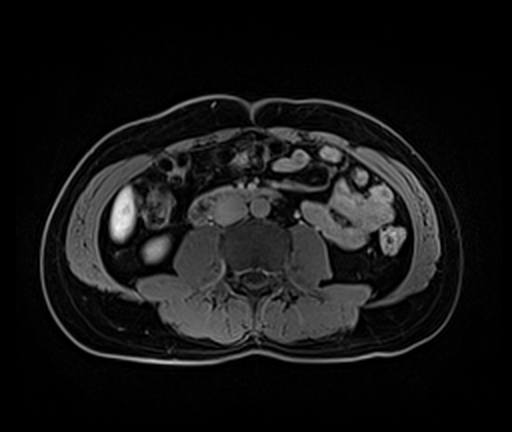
Preoperative liver MRI, hepatobiliary phase (gadoxetate), axial slice.
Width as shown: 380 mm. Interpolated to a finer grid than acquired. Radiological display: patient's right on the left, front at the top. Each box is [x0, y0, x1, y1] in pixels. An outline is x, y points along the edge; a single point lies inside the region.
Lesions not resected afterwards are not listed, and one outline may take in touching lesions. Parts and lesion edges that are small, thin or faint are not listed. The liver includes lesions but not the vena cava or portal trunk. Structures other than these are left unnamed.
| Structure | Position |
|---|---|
| liver | outline 122,190 129,190 131,194 133,213 131,214 131,225 127,233 123,237 116,237 112,233 112,214 114,213 114,204 |
No lesion that was later resected is cut by this slice.